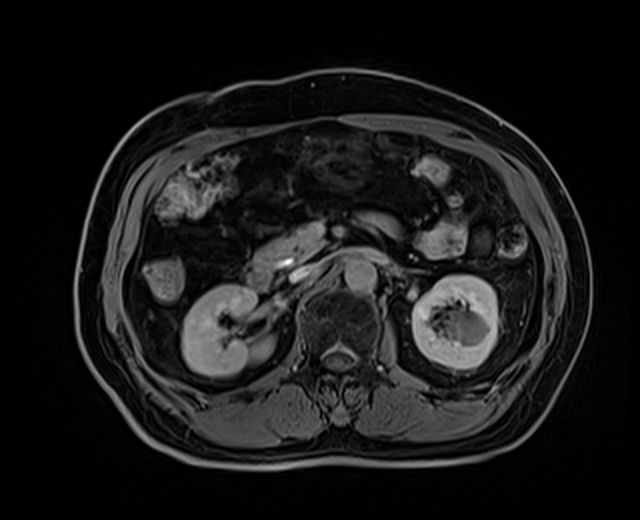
Gd-EOB-DTPA MRI, hepatobiliary phase, before liver resection, axial slice.
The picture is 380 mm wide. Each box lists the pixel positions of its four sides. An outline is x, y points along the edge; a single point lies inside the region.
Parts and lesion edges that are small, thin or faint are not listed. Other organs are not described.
The right back muscle group (paraspinal) occupies outline (290, 386) (303, 388) (308, 394) (329, 388) (337, 398) (325, 414) (325, 425) (311, 437) (284, 437) (277, 445) (230, 443) (214, 435) (198, 417) (200, 412) (209, 412) (216, 406) (257, 404) (269, 400) (272, 394). The left back muscle group (paraspinal) is seen at outline (382, 384) (413, 390) (424, 402) (477, 400) (485, 404) (487, 413) (481, 421) (463, 431) (458, 429) (431, 439) (362, 433) (358, 429) (360, 414) (346, 403) (346, 392) (352, 386) (365, 386) (373, 396).